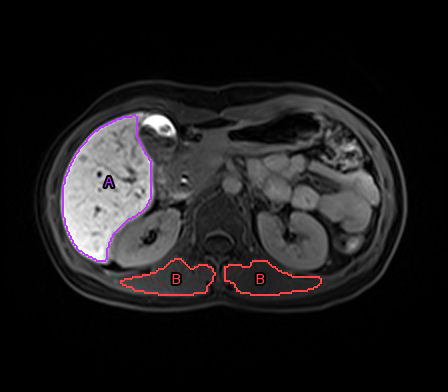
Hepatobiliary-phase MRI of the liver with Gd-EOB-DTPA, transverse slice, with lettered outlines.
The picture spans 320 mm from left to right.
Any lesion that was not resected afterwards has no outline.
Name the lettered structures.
A: liver
B: paraspinal musculature